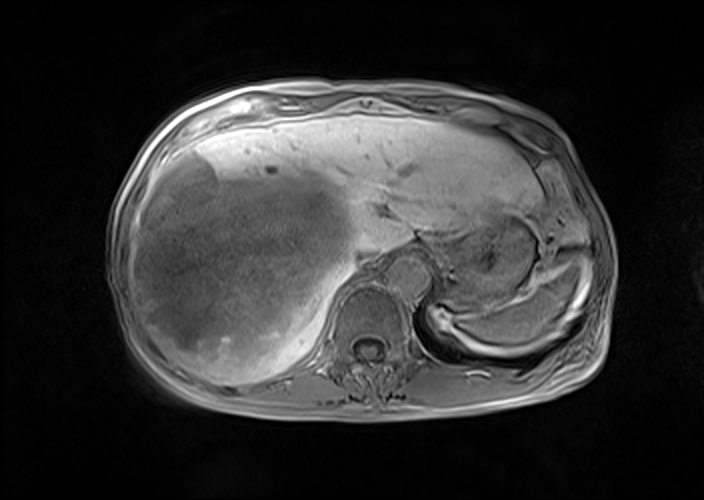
Gadoxetic acid (Gd-EOB-DTPA) enhanced liver MRI, hepatobiliary phase, axial slice.
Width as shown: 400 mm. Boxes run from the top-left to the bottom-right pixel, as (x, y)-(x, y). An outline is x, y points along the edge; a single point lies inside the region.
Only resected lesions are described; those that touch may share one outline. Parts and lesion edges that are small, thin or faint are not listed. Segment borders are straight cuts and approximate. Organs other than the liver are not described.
Segment 1: outline (376, 214) (387, 214) (407, 224) (413, 230) (413, 237) (391, 251) (360, 251) (358, 234). Segment 2: outline (382, 116) (423, 120) (493, 138) (513, 150) (529, 166) (543, 192) (545, 207) (541, 211) (506, 209) (447, 231) (410, 227) (388, 215) (384, 201). Segment 4 is seen at outline (332, 116) (381, 116) (385, 213) (372, 215) (359, 233) (240, 131) (248, 126) (271, 126) (290, 120). Segment 7 lies at outline (346, 254) (357, 254) (357, 269) (335, 290) (317, 341) (293, 365) (269, 377) (243, 383) (200, 377) (170, 359) (158, 347) (136, 311) (136, 298). Segment 8 is seen at outline (232, 128) (239, 128) (246, 138) (357, 232) (359, 251) (134, 299) (128, 285) (128, 240) (134, 214) (152, 174) (182, 146). Lesion: outline (186, 144) (199, 146) (218, 176) (278, 172) (307, 176) (329, 188) (349, 218) (347, 253) (323, 270) (315, 282) (309, 309) (293, 322) (281, 353) (255, 375) (212, 375) (178, 361) (136, 303) (134, 258) (142, 210) (164, 166), in segments 7 and 8, measuring 137 mm on this slice, hypointense to the surrounding liver.